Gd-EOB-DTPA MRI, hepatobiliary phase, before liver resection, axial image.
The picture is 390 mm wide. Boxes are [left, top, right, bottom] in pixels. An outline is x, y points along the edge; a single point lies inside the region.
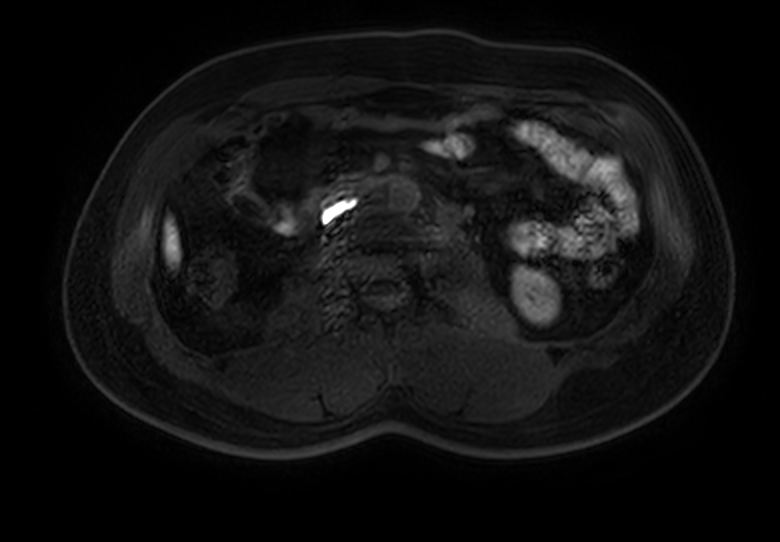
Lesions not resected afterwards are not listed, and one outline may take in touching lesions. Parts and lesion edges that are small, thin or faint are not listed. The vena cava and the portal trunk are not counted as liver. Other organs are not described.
{"liver": "outline 168,214 173,214 173,217 175,218 175,221 177,222 177,229 179,230 179,251 181,252 181,263 179,264 179,269 177,271 172,271 168,267 168,264 166,263 166,244 164,243 164,220 166,219 166,216", "right back muscle group (paraspinal)": "outline 358,324 373,324 383,332 383,339 389,340 389,365 381,381 349,411 337,415 324,413 319,419 286,419 262,413 222,385 222,372 242,358 285,350 345,332", "left back muscle group (paraspinal)": "outline 434,324 469,324 541,348 553,368 553,381 549,382 545,399 519,421 499,425 480,425 469,417 452,419 430,411 410,383 406,362 400,361 400,328 429,328"}
No resected lesion lies on this slice.